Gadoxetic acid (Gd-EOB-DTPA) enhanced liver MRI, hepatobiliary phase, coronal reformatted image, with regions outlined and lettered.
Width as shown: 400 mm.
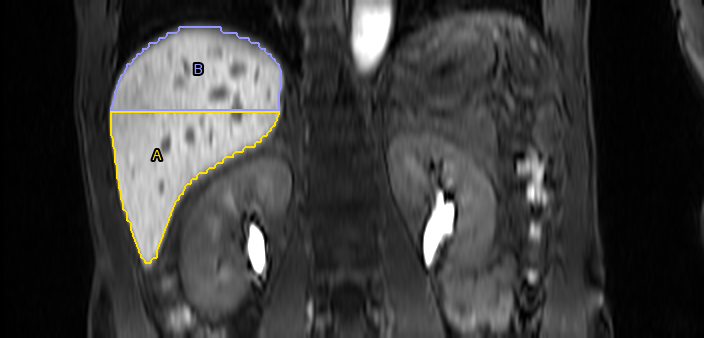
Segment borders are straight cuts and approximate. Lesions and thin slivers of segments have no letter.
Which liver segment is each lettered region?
A: segment VI
B: segment VII